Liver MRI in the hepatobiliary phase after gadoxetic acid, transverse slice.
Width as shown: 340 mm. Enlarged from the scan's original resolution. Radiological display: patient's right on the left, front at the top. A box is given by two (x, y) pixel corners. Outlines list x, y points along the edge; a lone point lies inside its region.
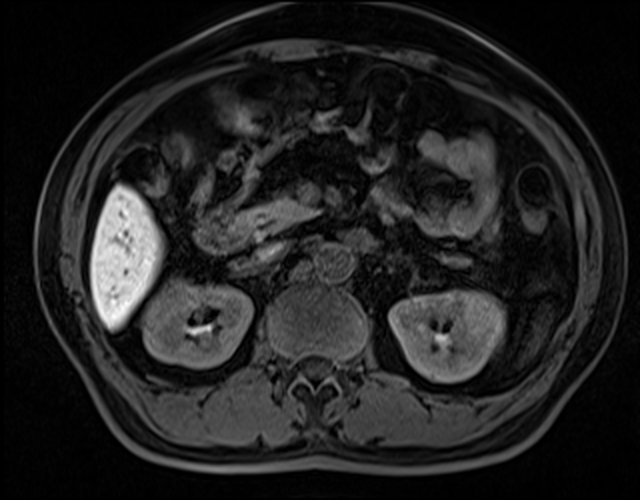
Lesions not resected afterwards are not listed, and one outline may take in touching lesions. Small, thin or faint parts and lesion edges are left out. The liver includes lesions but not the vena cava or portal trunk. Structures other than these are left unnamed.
The liver lies at outline (118, 182) (127, 186) (151, 212) (163, 240) (165, 257) (147, 291) (121, 327) (112, 333) (102, 323) (94, 303) (90, 258) (100, 212). The right paraspinal muscle group occupies outline (260, 378) (273, 384) (276, 406) (288, 390) (307, 406) (301, 423) (291, 420) (297, 437) (285, 445) (268, 445) (261, 433) (245, 445) (188, 439) (172, 431) (152, 403) (166, 394) (197, 396) (201, 410) (216, 392). Left paraspinal muscle group: outline (368, 378) (380, 386) (401, 386) (424, 408) (434, 402) (467, 404) (475, 425) (445, 443) (394, 445) (379, 435) (367, 443) (342, 441) (338, 430) (344, 420) (328, 425) (322, 408) (338, 396) (355, 406) (356, 388).